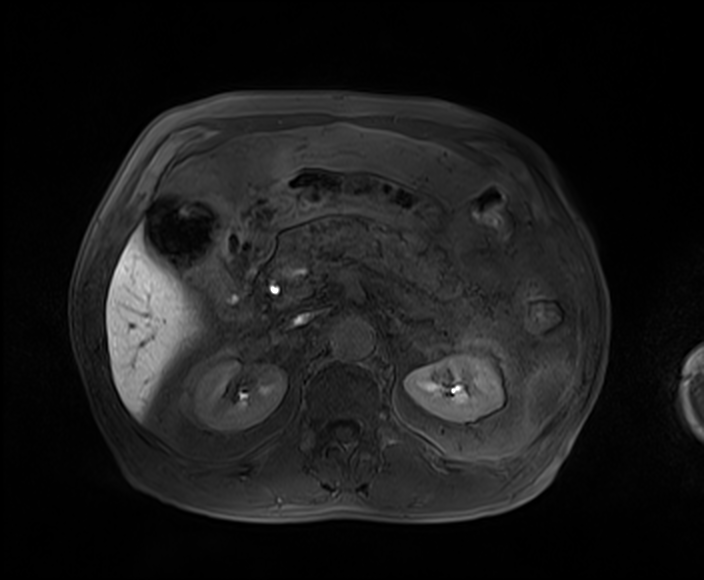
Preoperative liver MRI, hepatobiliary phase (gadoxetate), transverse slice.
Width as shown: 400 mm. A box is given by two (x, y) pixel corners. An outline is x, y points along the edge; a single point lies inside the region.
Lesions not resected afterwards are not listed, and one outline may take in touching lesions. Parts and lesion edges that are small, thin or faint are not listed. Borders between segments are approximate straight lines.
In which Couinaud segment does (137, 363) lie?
S6.
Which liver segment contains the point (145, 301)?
S5.
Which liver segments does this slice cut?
S5 and S6.
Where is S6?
Outline (108, 338) (201, 339) (186, 347) (169, 362) (151, 392) (143, 415) (138, 417) (124, 403) (116, 387) (108, 353).
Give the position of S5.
Outline (138, 228) (145, 251) (179, 280) (195, 300) (203, 322) (201, 337) (108, 337) (108, 292) (120, 258).